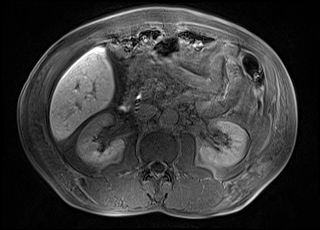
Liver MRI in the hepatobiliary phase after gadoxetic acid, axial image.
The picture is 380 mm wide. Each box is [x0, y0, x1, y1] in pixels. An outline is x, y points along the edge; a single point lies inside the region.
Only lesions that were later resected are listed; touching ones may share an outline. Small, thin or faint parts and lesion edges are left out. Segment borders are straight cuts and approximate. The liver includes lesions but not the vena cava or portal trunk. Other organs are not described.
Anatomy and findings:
- Liver: [50, 48, 113, 138]
- Right back muscle group (paraspinal): [86, 177, 155, 207]
- Left back muscle group (paraspinal): [160, 179, 223, 210]
No lesion that was later resected is cut by this slice.